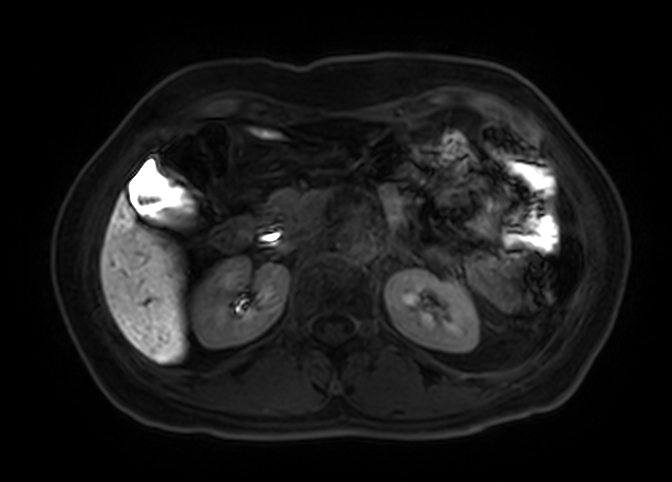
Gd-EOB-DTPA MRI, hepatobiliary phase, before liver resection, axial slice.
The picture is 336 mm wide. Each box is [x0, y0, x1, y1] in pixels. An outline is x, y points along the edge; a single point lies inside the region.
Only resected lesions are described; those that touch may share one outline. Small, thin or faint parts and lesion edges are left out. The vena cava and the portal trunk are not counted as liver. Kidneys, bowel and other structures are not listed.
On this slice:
- Liver: [102, 194, 183, 361]